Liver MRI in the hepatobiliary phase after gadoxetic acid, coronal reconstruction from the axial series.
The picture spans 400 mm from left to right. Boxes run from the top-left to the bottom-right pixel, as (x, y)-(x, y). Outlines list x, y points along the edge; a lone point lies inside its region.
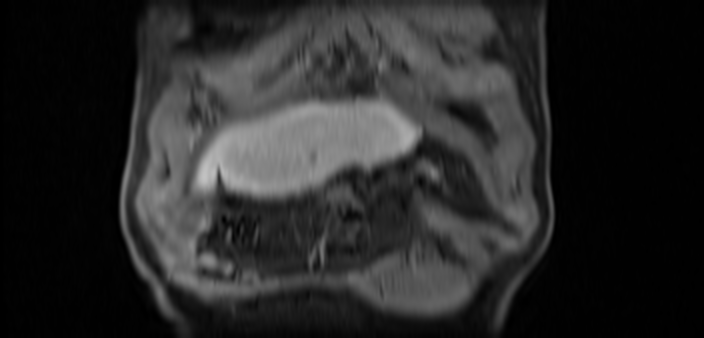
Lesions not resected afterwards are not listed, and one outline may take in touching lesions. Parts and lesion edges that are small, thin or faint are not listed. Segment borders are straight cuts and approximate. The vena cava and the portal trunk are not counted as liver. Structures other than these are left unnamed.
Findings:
- Liver: outline (281, 100) (390, 100) (394, 110) (399, 107) (399, 116) (403, 112) (421, 128) (421, 135) (412, 152) (397, 152) (384, 163) (341, 163) (332, 179) (322, 179) (306, 189) (289, 189) (287, 194) (227, 189) (221, 179) (215, 180) (217, 188) (211, 194) (196, 194) (192, 180) (214, 133) (228, 125) (224, 117) (272, 111)